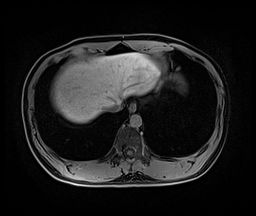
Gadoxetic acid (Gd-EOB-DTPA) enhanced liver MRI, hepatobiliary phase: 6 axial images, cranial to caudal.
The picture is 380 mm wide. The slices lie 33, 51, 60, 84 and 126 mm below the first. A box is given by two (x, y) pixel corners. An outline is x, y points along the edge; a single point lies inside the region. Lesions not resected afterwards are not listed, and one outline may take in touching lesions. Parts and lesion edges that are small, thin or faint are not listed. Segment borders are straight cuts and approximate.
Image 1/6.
Shows segments 2, 4, 7 and 8.
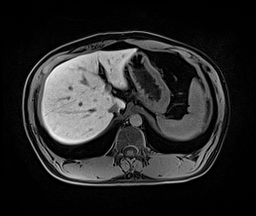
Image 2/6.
Shows segments 1, 3, 4, 7 and 8.
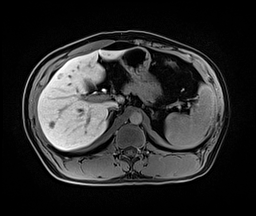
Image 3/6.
Shows segments 1, 3, 4, 5 and 6. Liver lesion 1 at (57, 73)-(62, 78), located in segment 5, longest diameter 11 mm here. Liver lesion 2 at (49, 121)-(54, 128), located in segment 6, longest diameter 12 mm here, hypointense relative to the liver.
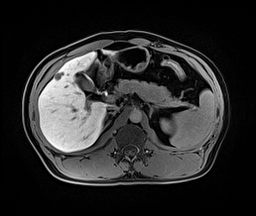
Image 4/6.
Shows segments 3, 4, 5 and 6. Liver lesion 1 at (55, 72)-(63, 80), located in segment 5, measuring 17 mm on this slice, darker than the surrounding parenchyma.
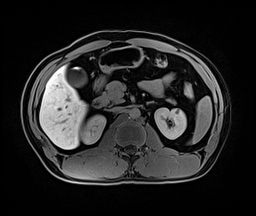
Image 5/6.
Shows segments 5 and 6.
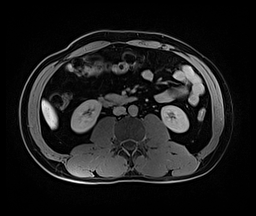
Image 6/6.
Shows the liver.
Overall: liver lesion 1 in segment 5, up to 17 mm across; liver lesion 2 in segment 6, up to 12 mm across; later resected.